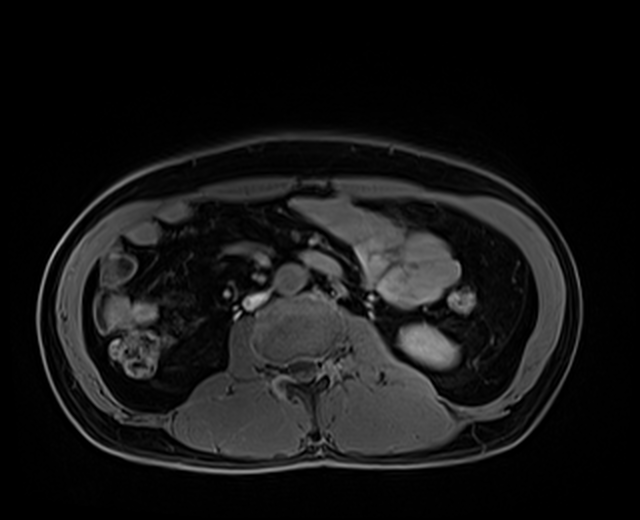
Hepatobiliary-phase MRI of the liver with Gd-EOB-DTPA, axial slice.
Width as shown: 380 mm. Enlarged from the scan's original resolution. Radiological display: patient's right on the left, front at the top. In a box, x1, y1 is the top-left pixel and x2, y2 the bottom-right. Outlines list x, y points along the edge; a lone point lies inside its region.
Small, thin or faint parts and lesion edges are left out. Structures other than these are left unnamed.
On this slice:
- Right paraspinal muscle group (erector spinae): outline 244,390 259,390 270,402 285,400 295,402 301,408 301,413 307,418 307,429 291,451 277,455 238,455 188,445 178,437 174,418 182,410 210,400 229,400
- Left paraspinal muscle group (erector spinae): outline 350,380 359,380 366,386 385,384 417,390 435,402 447,416 449,429 429,443 409,447 383,451 338,449 334,440 322,433 318,404 334,388 345,386